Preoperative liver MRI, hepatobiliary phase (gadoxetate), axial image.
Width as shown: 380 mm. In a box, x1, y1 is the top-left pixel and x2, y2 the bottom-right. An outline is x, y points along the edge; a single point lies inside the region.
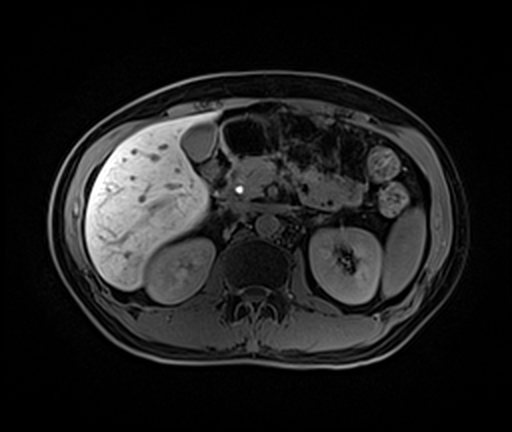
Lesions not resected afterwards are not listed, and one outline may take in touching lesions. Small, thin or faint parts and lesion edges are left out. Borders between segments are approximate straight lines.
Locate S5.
Outline 180,118 183,118 187,129 179,140 179,147 207,190 207,203 203,213 90,199 100,170 124,140 148,126.
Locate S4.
Outline 198,114 213,114 213,117 207,121 200,121 199,123 194,123 188,127 184,121 184,118 187,118 188,116 197,116.
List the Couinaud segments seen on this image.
S4, S5 and S6.
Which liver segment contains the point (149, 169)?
S5.